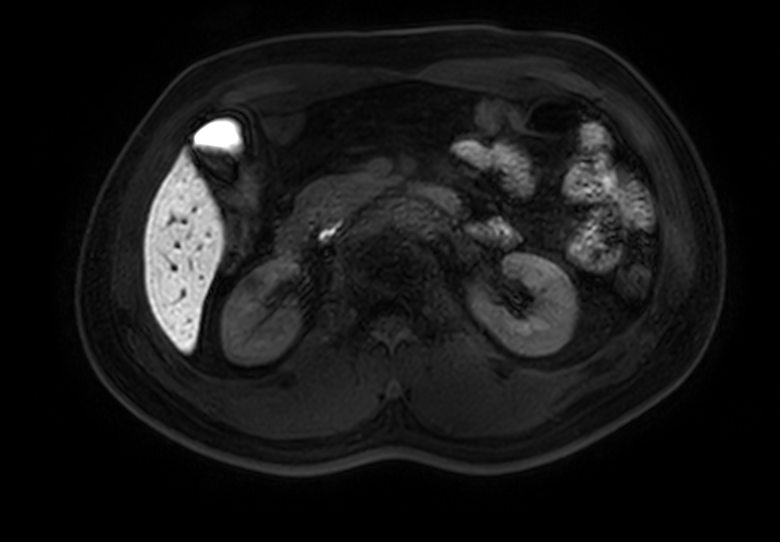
Preoperative liver MRI, hepatobiliary phase (gadoxetate), transverse slice.
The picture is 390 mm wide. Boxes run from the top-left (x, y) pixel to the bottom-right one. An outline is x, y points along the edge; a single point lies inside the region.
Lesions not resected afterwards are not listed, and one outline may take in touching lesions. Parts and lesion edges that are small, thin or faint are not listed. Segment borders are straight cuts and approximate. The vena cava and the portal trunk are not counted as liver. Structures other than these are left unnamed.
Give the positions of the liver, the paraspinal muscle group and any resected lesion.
The liver is seen at (144, 152) to (221, 353). The right paraspinal muscle group is seen at (228, 352) to (391, 433). The left paraspinal muscle group is seen at (402, 334) to (559, 433).
This slice passes through no resected lesion.